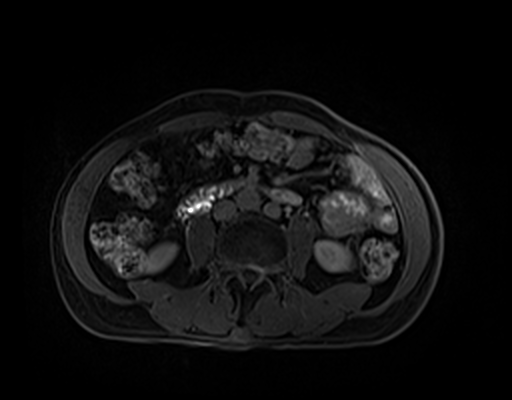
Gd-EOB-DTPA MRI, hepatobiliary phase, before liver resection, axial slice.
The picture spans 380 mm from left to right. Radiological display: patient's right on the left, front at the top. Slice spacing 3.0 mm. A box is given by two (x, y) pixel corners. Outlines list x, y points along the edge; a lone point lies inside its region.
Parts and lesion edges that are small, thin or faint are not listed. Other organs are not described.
The right paraspinal muscle group lies at outline (218, 288) (227, 290) (231, 298) (231, 311) (237, 310) (237, 321) (232, 323) (225, 333) (210, 333) (195, 323) (178, 329) (162, 323) (150, 309) (162, 300) (173, 300) (178, 296) (204, 290) (207, 290) (209, 299) (213, 302). The left paraspinal muscle group occupies outline (288, 290) (295, 290) (312, 302) (321, 302) (341, 310) (345, 314) (343, 321) (321, 335) (294, 335) (293, 331) (285, 335) (258, 335) (246, 323) (246, 316) (266, 294) (275, 294) (281, 306).